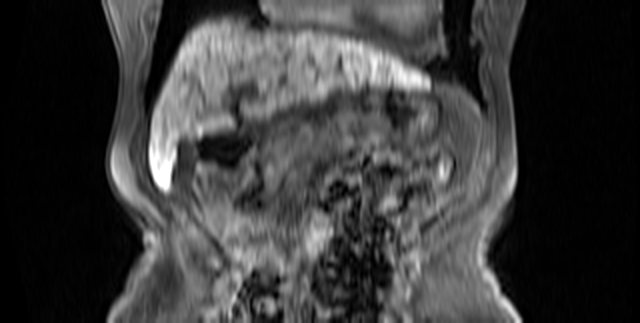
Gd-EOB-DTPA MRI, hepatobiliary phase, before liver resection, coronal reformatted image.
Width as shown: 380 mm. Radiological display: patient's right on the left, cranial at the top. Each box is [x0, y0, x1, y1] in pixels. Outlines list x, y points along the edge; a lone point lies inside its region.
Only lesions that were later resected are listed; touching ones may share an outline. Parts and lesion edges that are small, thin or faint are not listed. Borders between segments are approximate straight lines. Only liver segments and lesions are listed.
{"segment II (left lateral section, superior)": "[280, 30, 431, 85]", "segment III (left lateral section, inferior)": "outline 287,85 345,86 345,89 331,90 328,95 321,95 318,100 301,100 298,105 283,105 280,110 273,110 270,115 242,114 242,111 260,109 260,91 263,86", "segment IV (left medial section)": "outline 203,20 238,20 247,30 278,30 286,35 287,84 263,85 260,90 258,85 237,85 229,92 227,102 233,117 230,125 203,130 200,135 180,135 174,112 184,79 184,41", "segment V (right anterior section, inferior)": "[150, 116, 179, 186]", "segment VIII (right anterior section, superior)": "outline 181,45 183,45 185,59 183,61 183,79 177,109 173,112 173,115 154,115 174,61 178,59 180,54"}